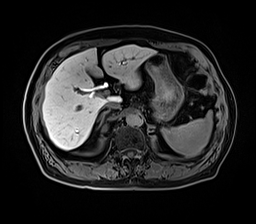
Liver MRI in the hepatobiliary phase after gadoxetic acid, axial slice.
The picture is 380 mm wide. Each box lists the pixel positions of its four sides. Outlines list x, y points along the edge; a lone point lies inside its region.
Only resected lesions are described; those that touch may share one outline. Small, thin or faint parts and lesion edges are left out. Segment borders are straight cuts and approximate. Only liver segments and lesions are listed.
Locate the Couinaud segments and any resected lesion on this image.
Segment I lies at outline (111, 96) (119, 96) (121, 98) (121, 100) (120, 101) (110, 101) (109, 100) (106, 101) (106, 99). Segment III occupies outline (126, 45) (136, 45) (155, 51) (155, 53) (146, 58) (136, 68) (139, 84) (135, 88) (128, 87) (117, 77) (110, 75) (103, 65) (103, 56) (105, 53). Segment IV occupies outline (91, 48) (96, 49) (96, 65) (102, 72) (101, 76) (95, 76) (86, 71) (92, 82) (92, 86) (65, 61) (68, 58). Segment V occupies outline (64, 61) (91, 86) (87, 90) (82, 90) (77, 88) (77, 91) (82, 95) (90, 95) (93, 97) (98, 97) (105, 100) (105, 102) (102, 105) (43, 105) (45, 99) (46, 86) (56, 69). Segment VI is seen at outline (87, 105) (101, 105) (101, 106) (96, 113) (93, 123) (85, 139) (77, 146) (69, 149) (65, 149) (58, 146) (49, 135) (49, 132) (44, 119) (43, 106) (77, 107).
No resected lesion lies on this slice.